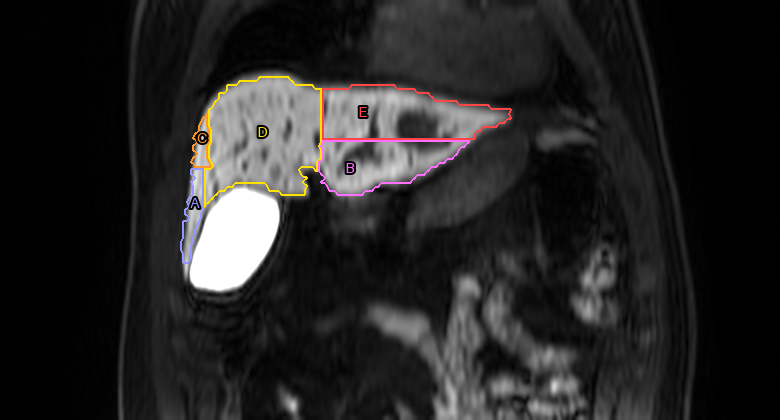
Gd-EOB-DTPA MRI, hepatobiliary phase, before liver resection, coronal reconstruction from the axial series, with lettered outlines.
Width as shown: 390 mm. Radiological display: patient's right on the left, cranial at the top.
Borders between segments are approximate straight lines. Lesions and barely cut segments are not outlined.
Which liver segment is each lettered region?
A: segment V
B: segment III
C: segment VIII
D: segment IV
E: segment II